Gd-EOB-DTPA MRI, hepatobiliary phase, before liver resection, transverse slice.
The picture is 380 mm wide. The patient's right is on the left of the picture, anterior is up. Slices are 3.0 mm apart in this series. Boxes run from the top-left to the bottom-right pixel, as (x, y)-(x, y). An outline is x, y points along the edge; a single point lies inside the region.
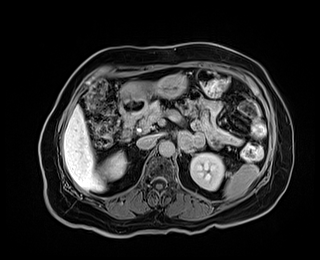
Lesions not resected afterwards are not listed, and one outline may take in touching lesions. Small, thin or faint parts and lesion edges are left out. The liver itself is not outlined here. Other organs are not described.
Spleen: (226, 164)-(257, 197). The right paraspinal muscle group occupies (106, 191)-(155, 217). The left paraspinal muscle group lies at (164, 194)-(212, 219).